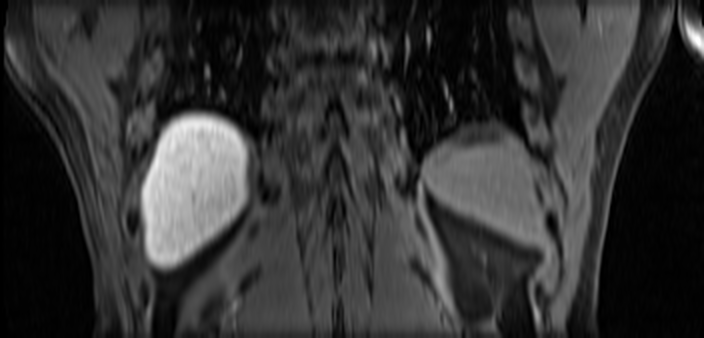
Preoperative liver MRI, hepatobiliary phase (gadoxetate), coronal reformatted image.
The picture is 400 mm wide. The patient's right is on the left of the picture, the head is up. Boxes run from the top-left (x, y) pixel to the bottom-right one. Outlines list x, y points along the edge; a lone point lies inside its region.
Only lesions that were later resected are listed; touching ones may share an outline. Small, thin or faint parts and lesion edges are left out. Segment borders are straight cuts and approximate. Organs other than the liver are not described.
S6 lies at outline 159,137 244,137 249,143 245,170 247,194 239,215 202,247 195,247 191,257 176,268 161,268 158,263 149,263 142,246 144,223 140,215 140,186 144,183. S7 occupies outline 185,111 204,111 207,116 222,116 224,121 232,121 243,136 162,136 168,122 175,121 176,117 182,116.
No lesion that was later resected is cut by this slice.